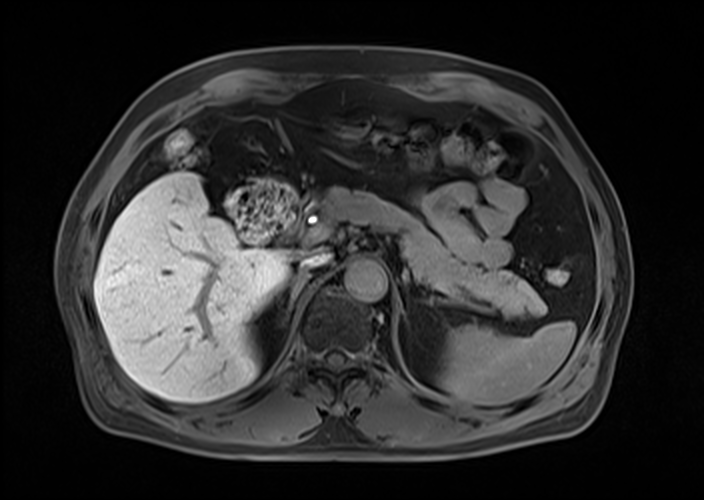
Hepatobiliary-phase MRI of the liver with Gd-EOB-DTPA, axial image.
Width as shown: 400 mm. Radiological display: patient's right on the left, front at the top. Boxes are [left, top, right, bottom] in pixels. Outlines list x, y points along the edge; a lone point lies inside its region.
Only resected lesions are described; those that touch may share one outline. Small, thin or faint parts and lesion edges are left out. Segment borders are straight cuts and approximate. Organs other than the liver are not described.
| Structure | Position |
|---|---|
| segment 5 | outline 172,172 197,174 209,215 233,228 240,250 285,252 285,283 277,289 94,289 94,274 114,222 146,186 |
| segment 6 | outline 94,290 269,290 269,299 247,322 245,345 257,366 257,375 247,385 201,403 170,401 144,389 118,367 98,321 |